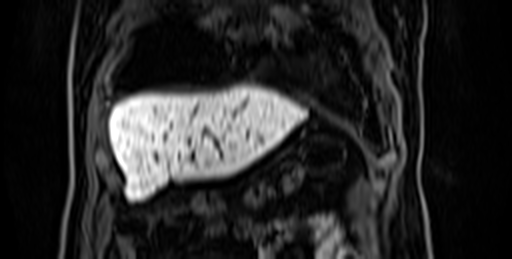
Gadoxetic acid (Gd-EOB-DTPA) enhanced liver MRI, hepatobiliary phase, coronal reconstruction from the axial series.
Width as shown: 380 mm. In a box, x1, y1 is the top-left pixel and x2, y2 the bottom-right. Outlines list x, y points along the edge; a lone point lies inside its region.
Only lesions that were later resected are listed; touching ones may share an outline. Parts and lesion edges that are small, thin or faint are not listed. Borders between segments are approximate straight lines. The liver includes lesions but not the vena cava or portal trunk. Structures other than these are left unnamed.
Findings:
- Liver: x1=110 y1=85 x2=307 y2=197